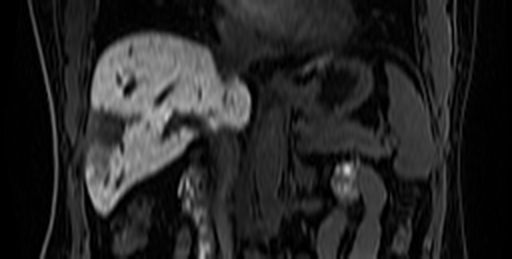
Hepatobiliary-phase MRI of the liver with Gd-EOB-DTPA, coronal reconstruction from the axial series.
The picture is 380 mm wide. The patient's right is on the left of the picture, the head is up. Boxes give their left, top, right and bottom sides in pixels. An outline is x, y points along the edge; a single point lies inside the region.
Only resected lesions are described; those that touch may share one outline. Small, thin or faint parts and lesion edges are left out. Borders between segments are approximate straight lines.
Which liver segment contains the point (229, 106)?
Segment I.
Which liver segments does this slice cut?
Segments I, V and VIII.
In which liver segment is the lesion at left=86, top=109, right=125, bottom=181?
Segment V.
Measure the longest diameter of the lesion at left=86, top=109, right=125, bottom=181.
About 57 mm.
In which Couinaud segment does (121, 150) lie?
Segment V.
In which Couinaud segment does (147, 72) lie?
Segment VIII.